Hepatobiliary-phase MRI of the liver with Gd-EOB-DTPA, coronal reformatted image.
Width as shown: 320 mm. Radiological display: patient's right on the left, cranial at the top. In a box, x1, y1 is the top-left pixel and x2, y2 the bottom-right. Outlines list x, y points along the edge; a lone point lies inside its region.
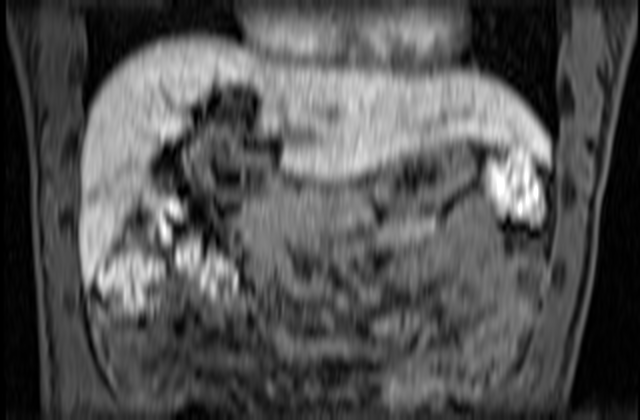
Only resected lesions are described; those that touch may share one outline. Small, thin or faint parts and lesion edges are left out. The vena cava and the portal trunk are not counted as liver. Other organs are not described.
{"liver": "outline 177,35 210,35 259,63 293,70 380,70 383,77 474,70 531,113 549,159 502,139 441,139 391,153 344,181 305,181 282,166 292,134 260,131 252,85 211,83 189,106 187,124 153,141 143,187 85,279 82,162 92,106 131,56", "lesion": "outline 93,182 103,183 103,194 99,197 99,208 98,209 88,208 88,190 92,187; 15 mm across on this slice"}